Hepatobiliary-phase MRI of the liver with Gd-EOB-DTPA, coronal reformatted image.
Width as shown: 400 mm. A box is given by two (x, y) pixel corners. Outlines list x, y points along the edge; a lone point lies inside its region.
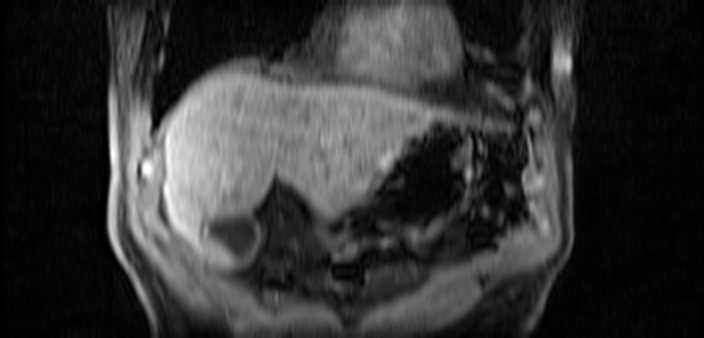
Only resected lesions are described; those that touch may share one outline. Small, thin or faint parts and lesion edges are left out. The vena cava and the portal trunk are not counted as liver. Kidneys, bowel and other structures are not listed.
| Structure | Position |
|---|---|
| liver | outline (233, 58) (252, 58) (253, 72) (275, 85) (375, 85) (423, 106) (440, 106) (451, 112) (451, 120) (433, 120) (418, 136) (403, 136) (389, 172) (377, 173) (361, 199) (336, 216) (321, 216) (306, 194) (275, 173) (250, 210) (206, 216) (209, 225) (199, 233) (201, 252) (196, 252) (172, 225) (164, 199) (166, 122) (192, 85) |
No resected lesion lies on this slice.